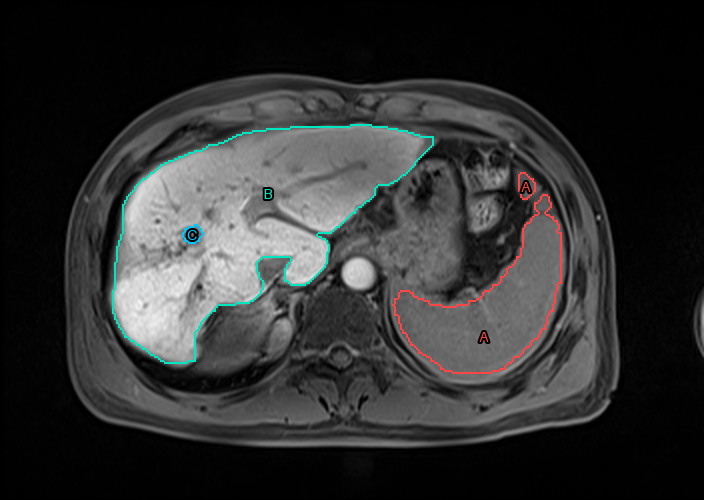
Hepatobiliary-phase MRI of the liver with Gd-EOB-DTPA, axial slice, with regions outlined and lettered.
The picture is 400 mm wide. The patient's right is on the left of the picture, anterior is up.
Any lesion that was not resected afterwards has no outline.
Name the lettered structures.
A: spleen
B: liver
C: liver lesion (later resected)